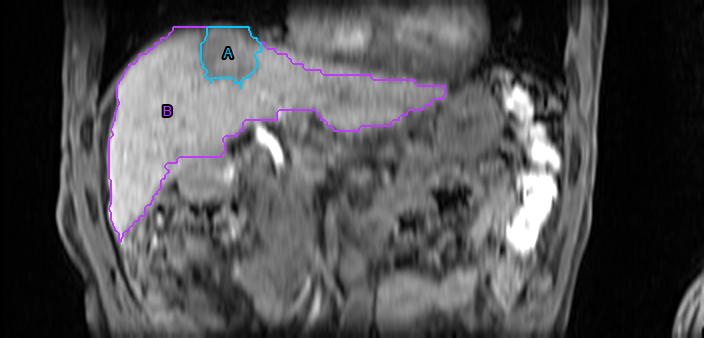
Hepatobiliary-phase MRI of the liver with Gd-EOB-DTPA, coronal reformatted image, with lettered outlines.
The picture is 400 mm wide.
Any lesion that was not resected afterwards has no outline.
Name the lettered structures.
A: liver lesion (later resected)
B: liver